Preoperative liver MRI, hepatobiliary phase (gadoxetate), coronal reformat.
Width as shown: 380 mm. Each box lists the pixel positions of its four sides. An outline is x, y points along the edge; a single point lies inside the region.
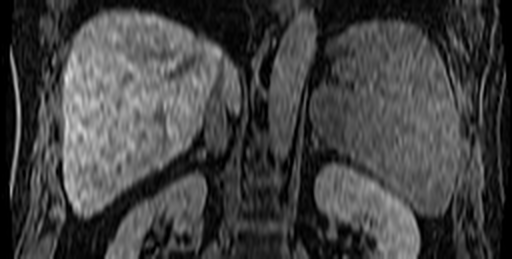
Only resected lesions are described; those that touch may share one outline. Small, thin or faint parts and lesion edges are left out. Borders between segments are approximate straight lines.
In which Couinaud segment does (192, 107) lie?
Segment VI.
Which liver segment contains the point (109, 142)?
Segment V.
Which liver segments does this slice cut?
Segments I, V, VI, VII and VIII.
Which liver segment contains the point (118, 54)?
Segment VIII.